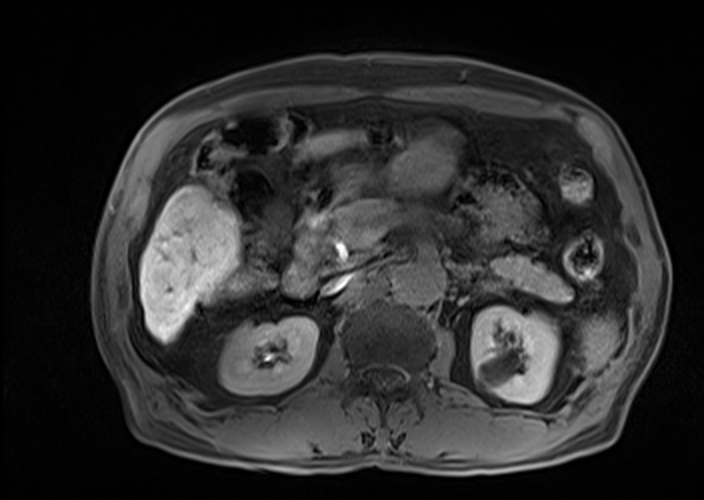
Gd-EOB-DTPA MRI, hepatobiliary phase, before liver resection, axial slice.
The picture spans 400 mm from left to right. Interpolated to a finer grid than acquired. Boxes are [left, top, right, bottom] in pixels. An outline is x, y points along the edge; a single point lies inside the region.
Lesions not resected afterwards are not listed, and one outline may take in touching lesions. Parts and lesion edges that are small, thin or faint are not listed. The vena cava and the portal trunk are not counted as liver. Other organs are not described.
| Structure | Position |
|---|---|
| liver | outline 184,188 205,192 218,208 233,216 237,261 209,293 193,302 179,329 164,341 154,335 146,323 142,303 142,260 166,204 and outline 358,130 365,134 365,139 361,143 348,145 339,151 321,157 300,157 300,142 306,138 313,138 316,134 322,132 357,132 |
| spleen | outline 598,320 605,320 613,326 613,341 609,342 603,361 588,365 588,356 584,355 582,347 582,334 588,329 588,324 |
| right paraspinal muscle group (erector spinae) | outline 316,398 333,398 342,408 350,402 373,406 375,423 359,436 359,453 344,451 339,457 326,457 317,449 254,453 238,449 218,435 218,428 226,422 271,416 292,402 |
| left paraspinal muscle group (erector spinae) | outline 406,404 416,414 424,406 481,406 494,414 519,414 541,422 545,437 535,447 505,457 400,455 400,438 392,437 386,420 392,410 |
No lesion that was later resected is cut by this slice.